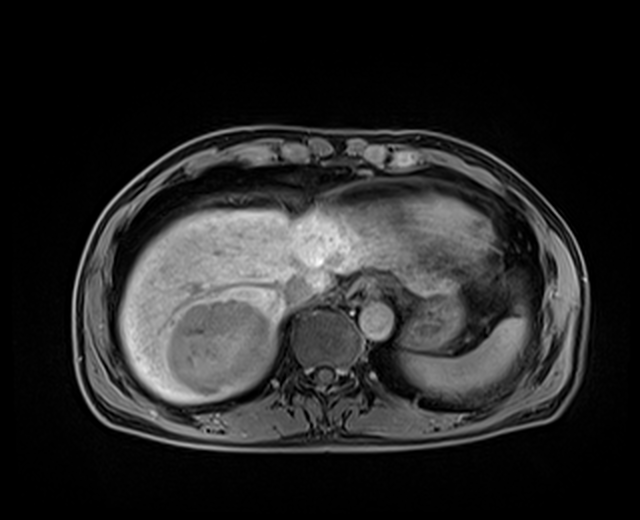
Liver MRI in the hepatobiliary phase after gadoxetic acid, axial image.
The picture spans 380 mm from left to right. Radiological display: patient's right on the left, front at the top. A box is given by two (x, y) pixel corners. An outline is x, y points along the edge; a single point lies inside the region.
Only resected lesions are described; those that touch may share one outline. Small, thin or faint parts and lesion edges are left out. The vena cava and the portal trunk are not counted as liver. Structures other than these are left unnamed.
{"liver": "outline (312, 208) (405, 234) (425, 267) (453, 280) (457, 289) (418, 295) (383, 269) (324, 269) (335, 285) (314, 291) (306, 281) (308, 270) (298, 269) (277, 286) (285, 311) (275, 326) (275, 353) (251, 387) (221, 399) (176, 403) (146, 385) (120, 347) (124, 294) (142, 254) (170, 228) (194, 216) (275, 210) (297, 220)", "spleen": "outline (506, 320) (519, 320) (523, 324) (523, 341) (517, 357) (501, 373) (469, 389) (430, 389) (418, 383) (402, 363) (406, 354) (422, 360) (453, 360) (469, 356) (477, 352)", "lesion": "(168, 300)-(275, 397); measuring 66 mm on this slice; hypointense relative to the liver"}